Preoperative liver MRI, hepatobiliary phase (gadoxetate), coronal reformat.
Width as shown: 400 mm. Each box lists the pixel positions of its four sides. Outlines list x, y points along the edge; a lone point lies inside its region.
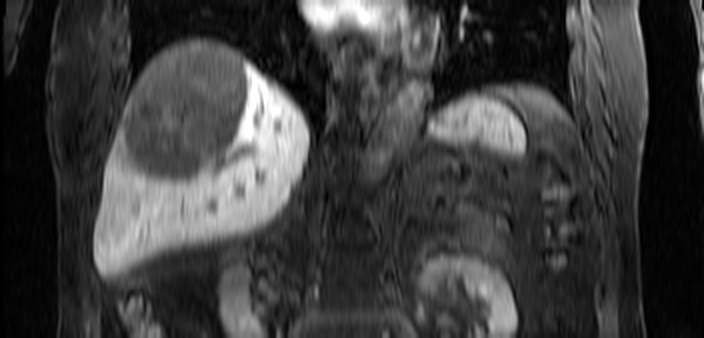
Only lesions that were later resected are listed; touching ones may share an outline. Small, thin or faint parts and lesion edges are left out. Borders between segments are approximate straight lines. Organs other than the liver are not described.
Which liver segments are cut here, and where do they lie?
Segment II: outline (451, 100) (500, 100) (521, 122) (525, 147) (451, 147) (449, 142) (439, 142) (436, 136) (430, 135) (430, 117) (436, 116). Segment V lies at outline (106, 169) (227, 169) (225, 236) (209, 237) (206, 242) (187, 242) (177, 252) (159, 252) (156, 258) (131, 263) (115, 276) (114, 284) (107, 284) (96, 267) (94, 252) (94, 233) (100, 220). Segment VI occupies outline (228, 169) (301, 169) (301, 172) (289, 186) (287, 199) (275, 215) (269, 217) (266, 226) (257, 226) (246, 237) (227, 237). Segment VII occupies outline (231, 42) (249, 63) (255, 64) (257, 77) (290, 100) (293, 109) (303, 117) (309, 141) (301, 168) (228, 168). Segment VIII occupies outline (187, 37) (218, 37) (221, 42) (229, 43) (227, 168) (106, 168) (128, 96) (140, 75) (146, 72) (152, 54) (156, 48) (166, 48) (169, 42) (184, 42). The hepatic lesion is seen at outline (190, 48) (215, 48) (243, 59) (247, 109) (237, 141) (225, 154) (226, 163) (211, 163) (194, 179) (145, 179) (130, 162) (122, 117) (150, 64), lying in segment VIII with extension into segment VII, measuring 88 mm on this slice, hypointense relative to the liver.